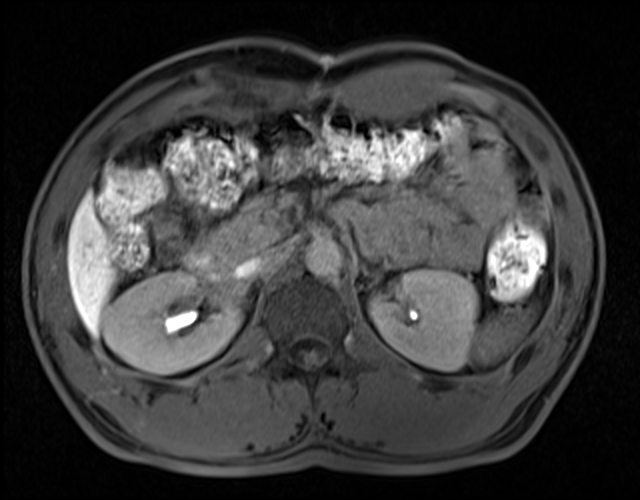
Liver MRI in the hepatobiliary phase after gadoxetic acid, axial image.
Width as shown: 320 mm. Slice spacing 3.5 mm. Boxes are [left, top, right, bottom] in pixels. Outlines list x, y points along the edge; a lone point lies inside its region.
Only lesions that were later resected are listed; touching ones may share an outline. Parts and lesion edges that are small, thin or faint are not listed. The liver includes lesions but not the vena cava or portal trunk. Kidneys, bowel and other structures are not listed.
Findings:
- Liver: [68, 198, 111, 331]
- Spleen: outline 524,310 531,310 533,317 521,337 491,361 478,361 474,357 474,346 482,326 487,326 490,320 507,320
- Right back muscle group (paraspinal): [146, 378, 305, 455]
- Left back muscle group (paraspinal): [320, 370, 491, 449]
No resected lesion lies on this slice.